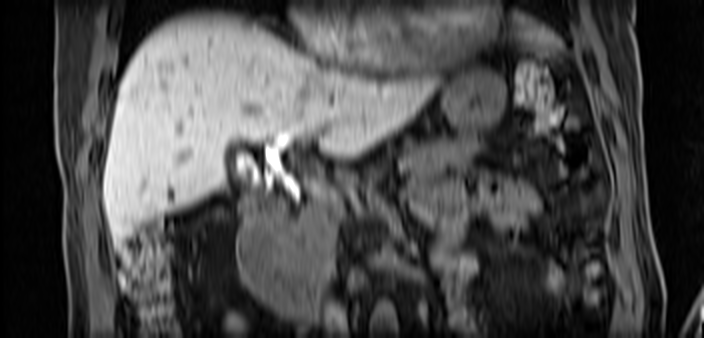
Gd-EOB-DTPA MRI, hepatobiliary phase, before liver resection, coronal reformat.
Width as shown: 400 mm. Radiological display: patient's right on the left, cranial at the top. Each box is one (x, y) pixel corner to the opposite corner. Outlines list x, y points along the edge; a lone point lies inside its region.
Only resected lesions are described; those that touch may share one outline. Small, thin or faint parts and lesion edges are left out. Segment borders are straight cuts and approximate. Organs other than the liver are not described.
S2 occupies outline 329,79 374,79 377,85 433,85 433,88 423,101 423,109 411,120 405,120 390,136 317,137 314,130 316,107 328,93. S3 lies at outline 319,137 382,137 383,141 374,142 359,157 324,157 318,151. S4: outline 257,31 268,32 301,58 312,58 323,74 339,75 327,80 327,93 315,107 317,142 245,142 241,137 238,122 250,107 236,89 218,83 216,59 243,32. S5 occupies outline 110,143 229,143 225,149 227,183 217,184 198,205 181,205 178,210 171,210 168,216 160,216 148,226 139,226 125,239 122,247 113,247 102,194. S8 lies at outline 190,11 233,11 257,27 256,31 243,31 215,59 219,64 213,75 217,83 225,90 236,90 249,107 237,122 241,141 110,142 116,96 132,54 167,21 188,16.
No lesion that was later resected is cut by this slice.